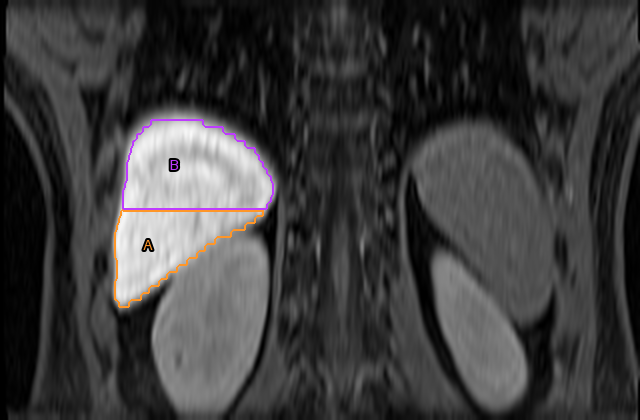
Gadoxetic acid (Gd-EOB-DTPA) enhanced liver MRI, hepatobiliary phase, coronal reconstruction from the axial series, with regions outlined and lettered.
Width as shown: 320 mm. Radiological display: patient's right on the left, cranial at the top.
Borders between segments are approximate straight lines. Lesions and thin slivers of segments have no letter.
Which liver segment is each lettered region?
A: segment 6
B: segment 7